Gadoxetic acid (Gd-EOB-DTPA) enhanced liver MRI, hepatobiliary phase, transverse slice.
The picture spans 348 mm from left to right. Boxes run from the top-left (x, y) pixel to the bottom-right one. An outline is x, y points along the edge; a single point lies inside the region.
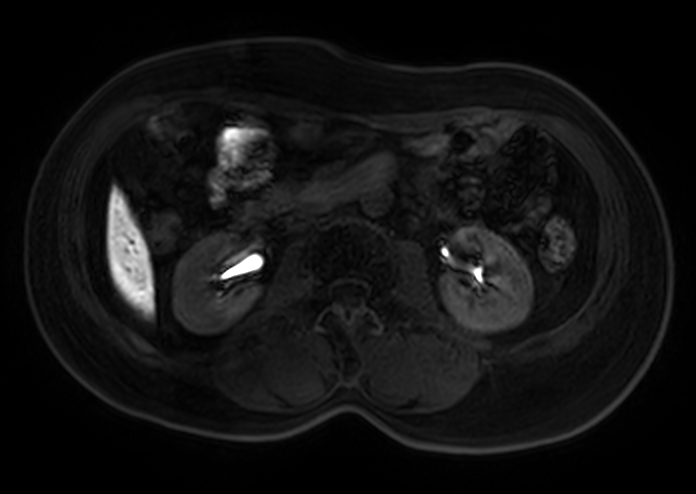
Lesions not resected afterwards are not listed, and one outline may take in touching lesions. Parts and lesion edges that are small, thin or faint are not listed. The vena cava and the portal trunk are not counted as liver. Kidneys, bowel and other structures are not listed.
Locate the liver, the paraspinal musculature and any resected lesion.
The liver is seen at outline 114,186 125,196 129,215 149,246 155,321 142,319 126,305 108,273 106,222. Right paraspinal musculature: outline 292,310 301,312 309,331 331,346 333,371 327,376 321,395 309,403 284,405 279,411 246,409 212,379 210,370 259,344 266,328. The left paraspinal musculature occupies outline 396,332 431,334 475,350 473,379 459,395 445,403 388,405 372,393 364,373 364,358 354,340 358,336 391,338.
This slice passes through no resected lesion.